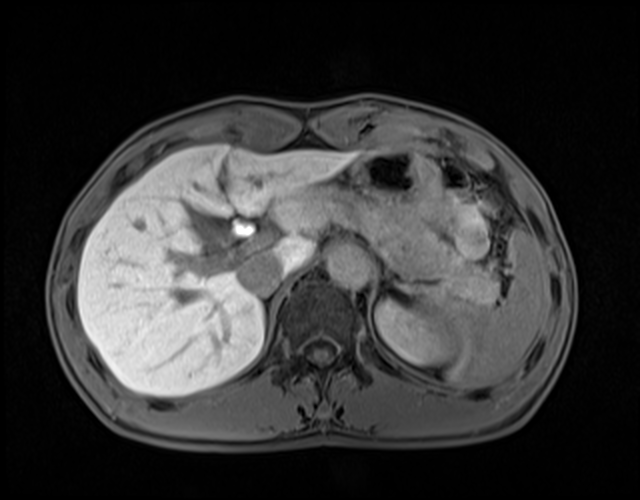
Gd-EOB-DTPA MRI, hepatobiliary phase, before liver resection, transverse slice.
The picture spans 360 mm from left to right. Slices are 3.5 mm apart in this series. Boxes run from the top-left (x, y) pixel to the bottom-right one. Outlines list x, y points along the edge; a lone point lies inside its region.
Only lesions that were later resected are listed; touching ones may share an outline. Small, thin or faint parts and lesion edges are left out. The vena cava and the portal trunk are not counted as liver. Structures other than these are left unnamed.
Liver: outline 210,142 254,152 361,153 315,184 325,221 303,236 315,242 315,253 287,277 274,246 290,234 269,213 201,218 203,235 233,260 243,287 263,302 261,347 241,371 205,389 185,395 138,393 106,369 78,319 74,280 80,250 90,226 126,184 162,156. Spleen: outline 518,230 535,242 545,266 547,313 543,325 525,355 503,375 458,387 448,381 446,372 464,351 464,330 451,313 428,298 434,292 451,296 486,316 503,306 516,277 508,252. The focal liver lesion is seen at outline 138,214 141,214 145,218 145,223 147,224 147,231 144,231 143,233 136,231 136,228 132,227 132,224 130,223 130,220 133,220, 11 mm across on this slice, darker than the surrounding parenchyma.